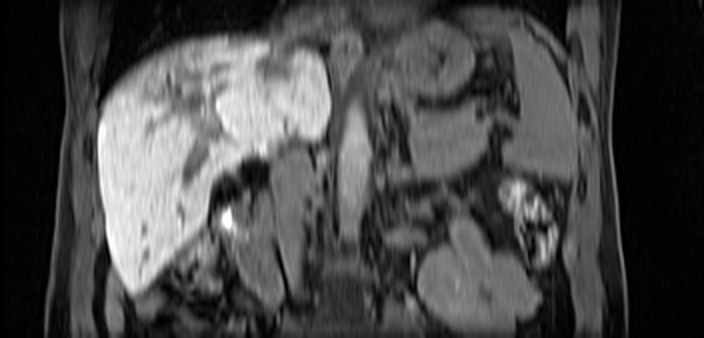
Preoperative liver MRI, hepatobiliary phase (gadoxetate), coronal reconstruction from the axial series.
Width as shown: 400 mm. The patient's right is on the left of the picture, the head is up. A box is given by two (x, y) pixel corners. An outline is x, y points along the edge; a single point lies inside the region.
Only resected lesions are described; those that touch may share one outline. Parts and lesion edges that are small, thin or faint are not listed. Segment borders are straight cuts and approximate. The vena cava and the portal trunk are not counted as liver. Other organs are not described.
{"liver": "(98, 37)-(331, 295)", "spleen": "(504, 32)-(571, 173)"}